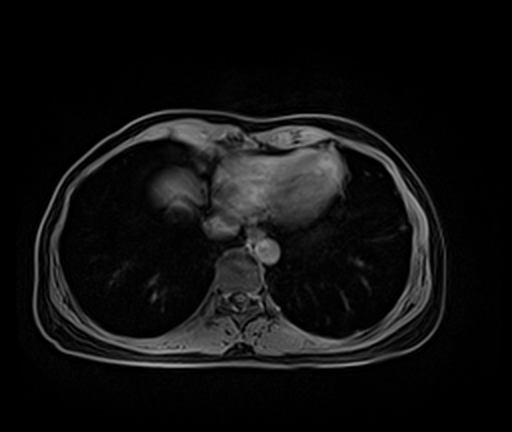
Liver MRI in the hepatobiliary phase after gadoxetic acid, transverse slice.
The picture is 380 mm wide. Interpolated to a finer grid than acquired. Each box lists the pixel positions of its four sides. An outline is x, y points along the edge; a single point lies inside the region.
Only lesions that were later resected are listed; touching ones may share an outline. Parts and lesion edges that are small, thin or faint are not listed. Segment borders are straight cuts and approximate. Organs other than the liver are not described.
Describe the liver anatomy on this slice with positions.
Segment 4 is seen at (171, 187).
This slice passes through no resected lesion.